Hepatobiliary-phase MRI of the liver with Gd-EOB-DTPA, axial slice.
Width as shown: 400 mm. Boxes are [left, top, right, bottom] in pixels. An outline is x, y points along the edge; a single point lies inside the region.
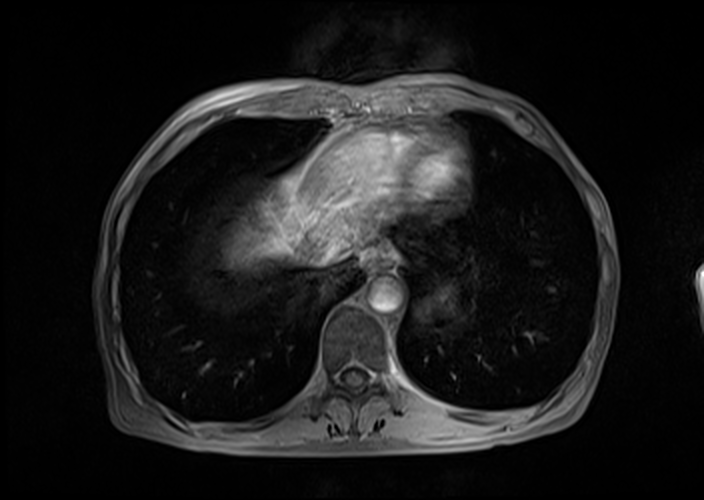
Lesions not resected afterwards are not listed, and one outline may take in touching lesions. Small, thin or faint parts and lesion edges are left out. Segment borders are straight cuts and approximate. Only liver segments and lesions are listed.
Couinaud segment VIII: (268, 240).
No lesion that was later resected is cut by this slice.